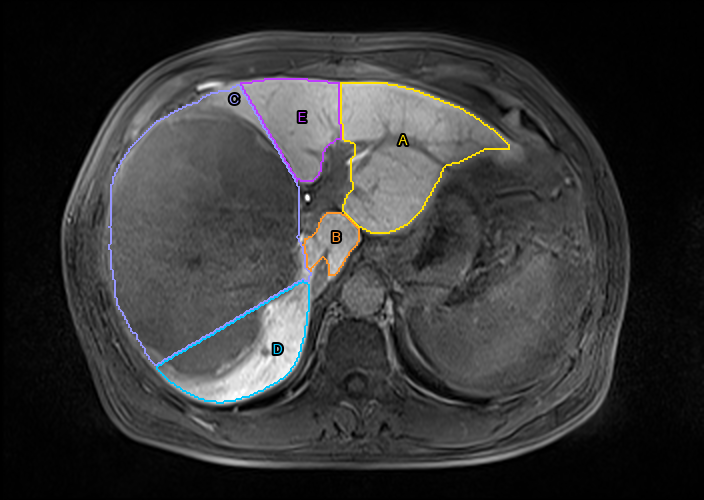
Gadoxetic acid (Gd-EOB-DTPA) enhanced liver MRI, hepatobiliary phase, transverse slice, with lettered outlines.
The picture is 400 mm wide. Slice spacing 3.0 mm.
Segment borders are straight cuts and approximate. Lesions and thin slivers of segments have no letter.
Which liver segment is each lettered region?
A: segment III (left lateral section, inferior)
B: segment I (caudate lobe)
C: segment V (right anterior section, inferior)
D: segment VI (right posterior section, inferior)
E: segment IV (left medial section)